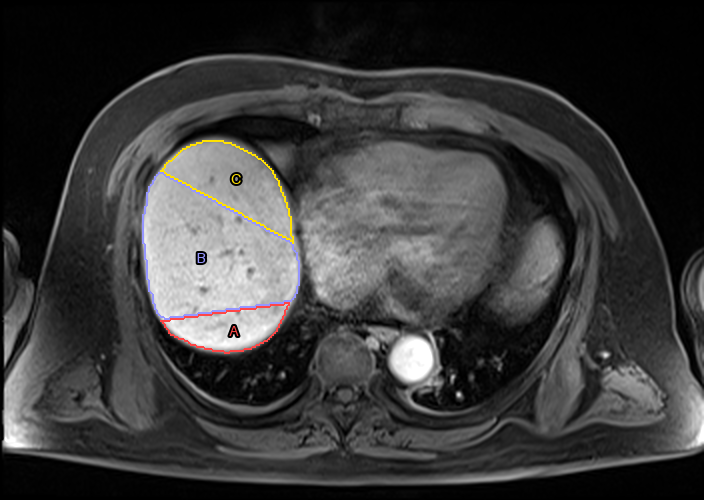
Liver MRI in the hepatobiliary phase after gadoxetic acid, axial slice, with regions outlined and lettered.
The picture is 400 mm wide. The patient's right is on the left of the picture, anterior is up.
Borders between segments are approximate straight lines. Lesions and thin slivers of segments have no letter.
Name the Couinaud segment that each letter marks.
A: segment VII
B: segment VIII
C: segment IV